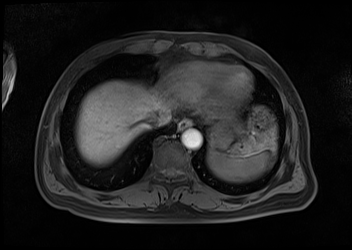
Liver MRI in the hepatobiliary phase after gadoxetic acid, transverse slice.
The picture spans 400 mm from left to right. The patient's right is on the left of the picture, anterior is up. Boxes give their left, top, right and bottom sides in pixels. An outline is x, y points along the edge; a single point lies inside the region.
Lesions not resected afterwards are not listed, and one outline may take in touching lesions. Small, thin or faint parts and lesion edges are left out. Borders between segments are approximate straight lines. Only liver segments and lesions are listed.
Segment IV lies at (136, 96). Segment VII lies at (105, 150). Segment VIII: (101, 117).